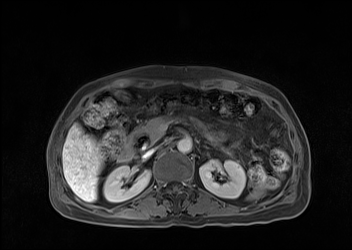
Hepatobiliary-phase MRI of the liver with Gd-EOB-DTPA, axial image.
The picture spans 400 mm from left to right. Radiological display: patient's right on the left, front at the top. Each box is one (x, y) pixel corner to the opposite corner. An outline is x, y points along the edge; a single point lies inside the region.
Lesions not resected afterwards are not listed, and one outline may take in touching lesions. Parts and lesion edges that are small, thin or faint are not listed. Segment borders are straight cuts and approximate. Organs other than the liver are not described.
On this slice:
- Segment 5: outline 75,122 78,123 85,134 94,141 99,154 98,159 63,164 63,143 70,127
- Segment 6: outline 99,159 100,167 97,173 96,200 93,202 87,202 79,197 67,182 64,176 63,165 83,163
This slice passes through no resected lesion.